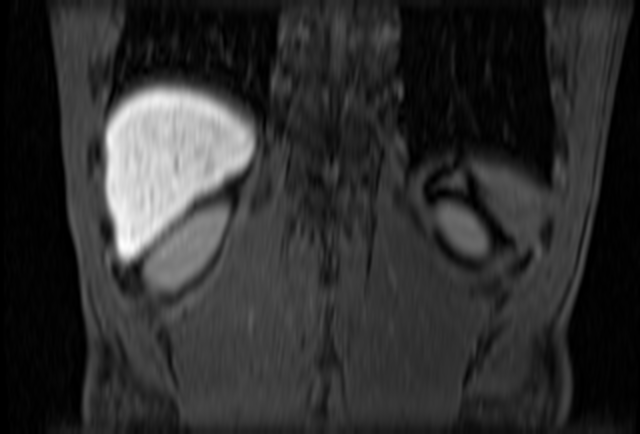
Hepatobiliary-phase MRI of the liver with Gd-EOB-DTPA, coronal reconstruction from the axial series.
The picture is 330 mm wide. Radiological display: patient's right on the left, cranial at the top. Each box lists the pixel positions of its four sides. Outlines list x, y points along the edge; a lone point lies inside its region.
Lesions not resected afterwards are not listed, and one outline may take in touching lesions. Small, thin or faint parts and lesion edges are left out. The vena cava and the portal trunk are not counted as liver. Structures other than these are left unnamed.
The liver lies at outline (137, 88) (214, 88) (217, 95) (224, 95) (227, 102) (247, 116) (253, 154) (242, 175) (227, 175) (218, 189) (197, 189) (186, 216) (181, 216) (178, 223) (169, 223) (154, 243) (145, 243) (139, 256) (130, 263) (119, 263) (110, 205) (104, 201) (104, 130) (118, 103) (124, 102) (127, 95) (134, 95). The spleen is seen at outline (485, 176) (520, 176) (523, 183) (545, 198) (545, 208) (538, 216) (529, 218) (533, 235) (528, 243) (521, 243) (502, 222) (500, 211) (490, 208) (486, 201) (490, 191) (482, 188).
No resected lesion lies on this slice.